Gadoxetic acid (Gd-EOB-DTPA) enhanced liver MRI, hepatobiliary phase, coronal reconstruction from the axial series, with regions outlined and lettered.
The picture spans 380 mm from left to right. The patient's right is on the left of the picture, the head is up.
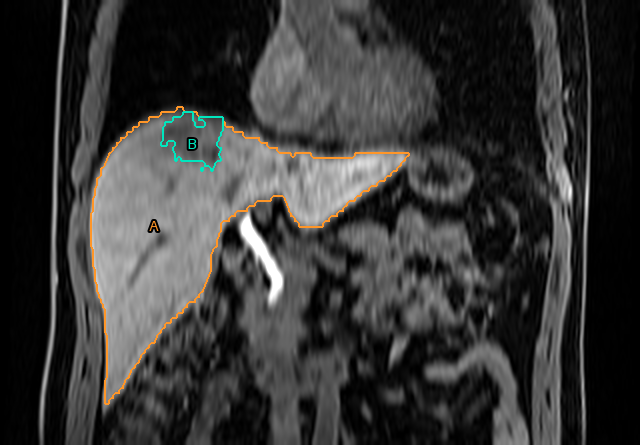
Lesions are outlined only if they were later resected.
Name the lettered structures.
A: liver
B: focal liver lesion (later resected)